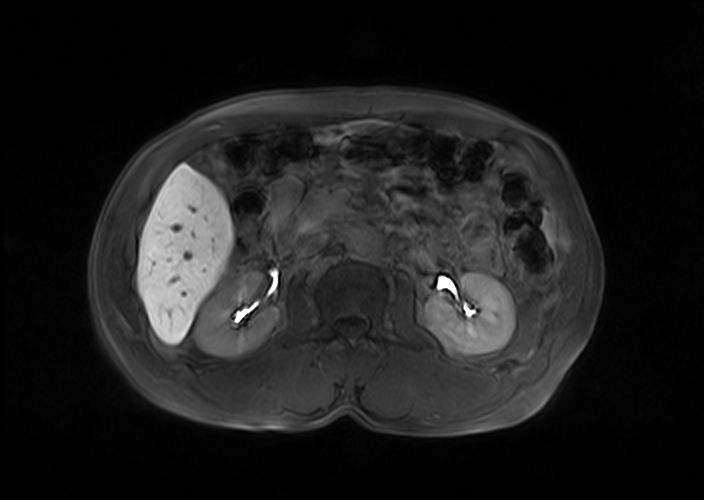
Gd-EOB-DTPA MRI, hepatobiliary phase, before liver resection, axial slice.
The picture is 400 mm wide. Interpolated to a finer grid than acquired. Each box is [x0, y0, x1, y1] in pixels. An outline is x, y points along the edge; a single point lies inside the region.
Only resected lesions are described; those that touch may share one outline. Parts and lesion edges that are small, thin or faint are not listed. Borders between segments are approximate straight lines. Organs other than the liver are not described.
Segment V: outline 182,162 215,184 229,206 233,237 227,257 140,257 144,224 150,217 156,196 166,178. Segment VI lies at outline 162,256 225,258 213,287 203,296 179,343 164,343 158,337 148,317 144,298 138,293 138,258.